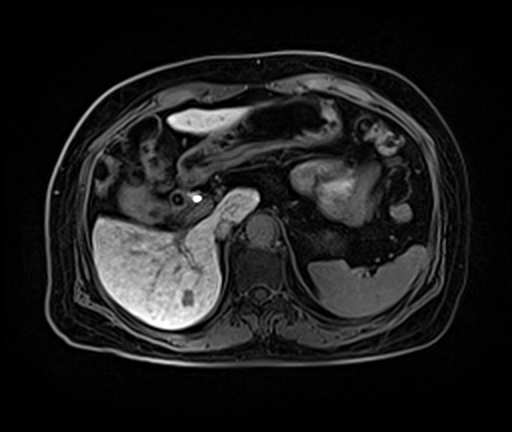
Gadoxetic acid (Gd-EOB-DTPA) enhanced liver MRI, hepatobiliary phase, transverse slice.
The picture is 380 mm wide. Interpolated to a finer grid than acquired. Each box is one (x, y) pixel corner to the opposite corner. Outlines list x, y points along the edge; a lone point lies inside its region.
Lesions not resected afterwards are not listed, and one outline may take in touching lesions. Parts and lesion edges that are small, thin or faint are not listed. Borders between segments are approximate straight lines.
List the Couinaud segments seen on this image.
Segments I, III, V and VI.
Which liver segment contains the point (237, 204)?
Segment I.
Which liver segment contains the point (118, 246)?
Segment V.